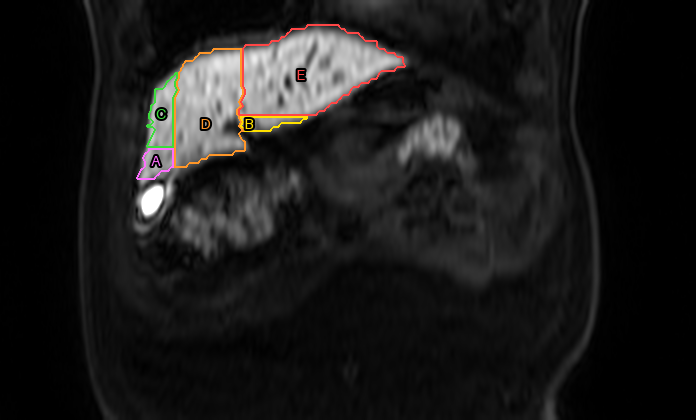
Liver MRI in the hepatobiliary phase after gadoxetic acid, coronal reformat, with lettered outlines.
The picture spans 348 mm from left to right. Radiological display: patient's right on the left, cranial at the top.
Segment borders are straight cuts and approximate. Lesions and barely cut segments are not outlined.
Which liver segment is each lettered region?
A: segment 5
B: segment 3
C: segment 8
D: segment 4
E: segment 2